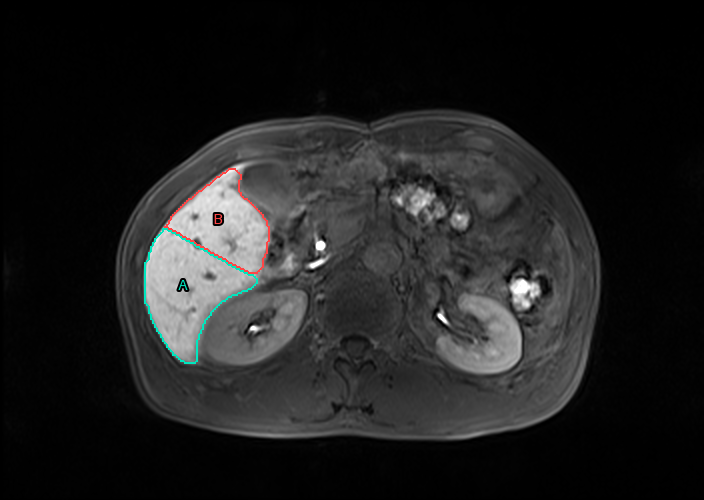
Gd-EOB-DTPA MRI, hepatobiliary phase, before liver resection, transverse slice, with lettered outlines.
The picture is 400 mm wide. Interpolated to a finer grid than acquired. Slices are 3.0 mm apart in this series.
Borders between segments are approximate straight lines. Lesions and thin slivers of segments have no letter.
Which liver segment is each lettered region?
A: S6
B: S5